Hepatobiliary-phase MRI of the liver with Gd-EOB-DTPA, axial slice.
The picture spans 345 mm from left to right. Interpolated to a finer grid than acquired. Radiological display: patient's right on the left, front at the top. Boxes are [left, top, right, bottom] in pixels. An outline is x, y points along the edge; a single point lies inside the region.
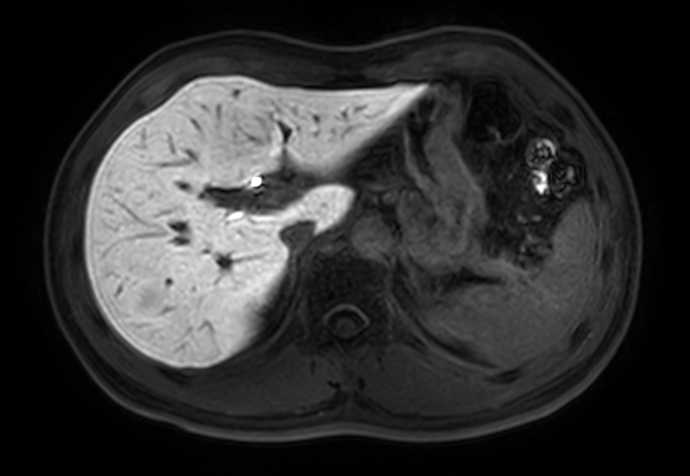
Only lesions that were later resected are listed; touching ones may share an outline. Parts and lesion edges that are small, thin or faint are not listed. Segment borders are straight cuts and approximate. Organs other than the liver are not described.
Segment I: outline 320,184 339,184 351,192 351,203 341,219 327,229 316,229 311,221 286,223 282,212. Segment III is seen at outline 390,86 419,86 421,91 335,167 320,171 296,163 288,149 290,128 282,113 282,88 363,90. Segment IV lies at outline 214,76 243,76 281,88 283,123 279,127 283,149 273,169 244,175 170,101 184,86. Segment V is seen at outline 166,102 171,102 243,174 235,185 206,185 201,195 228,214 281,214 285,223 279,231 210,233 174,225 167,231 86,233 90,190 104,156 124,130. Segment VI: outline 168,230 210,234 279,232 287,250 277,279 253,312 251,331 243,345 209,365 172,365 140,351 114,327 92,287 86,263 86,234.